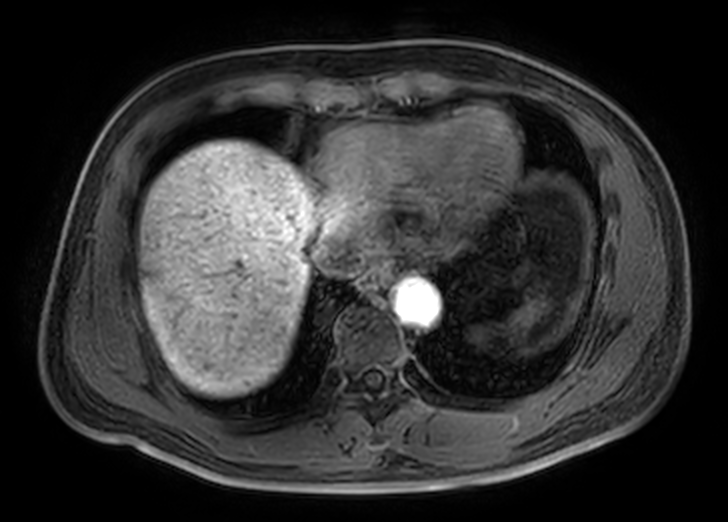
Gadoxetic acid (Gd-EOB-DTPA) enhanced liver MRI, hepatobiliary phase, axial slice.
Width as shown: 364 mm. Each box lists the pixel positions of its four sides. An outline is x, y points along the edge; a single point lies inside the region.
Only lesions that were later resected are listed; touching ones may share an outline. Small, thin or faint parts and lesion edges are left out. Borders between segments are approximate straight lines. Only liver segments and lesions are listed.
S4 occupies outline (212, 142) (245, 142) (285, 162) (299, 178) (311, 202) (311, 229) (300, 229) (176, 165) (192, 150). S7 is seen at outline (298, 252) (307, 268) (307, 279) (295, 331) (279, 369) (267, 381) (235, 395) (206, 393) (180, 379) (168, 363) (146, 311) (146, 274). S8 occupies outline (172, 164) (305, 230) (301, 251) (144, 273) (140, 255) (144, 206) (152, 186).
This slice passes through no resected lesion.